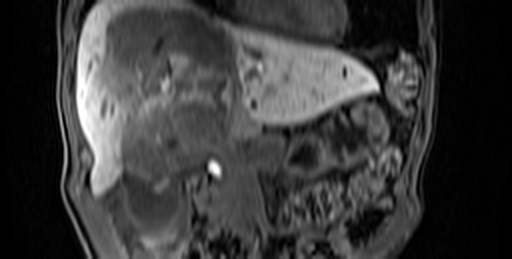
Gadoxetic acid (Gd-EOB-DTPA) enhanced liver MRI, hepatobiliary phase, coronal reformatted image.
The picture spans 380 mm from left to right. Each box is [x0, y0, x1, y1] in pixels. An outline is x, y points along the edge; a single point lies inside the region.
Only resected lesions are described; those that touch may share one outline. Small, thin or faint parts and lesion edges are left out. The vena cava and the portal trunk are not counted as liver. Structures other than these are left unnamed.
{"liver": "outline 96,0 189,0 230,28 337,45 373,69 379,91 331,104 299,128 265,124 236,149 212,153 200,173 175,173 178,181 141,181 129,169 96,197 96,150 82,132 74,91 80,29", "hepatic lesion": "outline 135,4 190,8 233,41 239,91 229,140 237,148 208,149 194,173 164,181 141,181 138,169 124,168 120,146 136,128 136,106 106,75 108,29; 134 mm across on this slice; hypointense relative to the liver"}